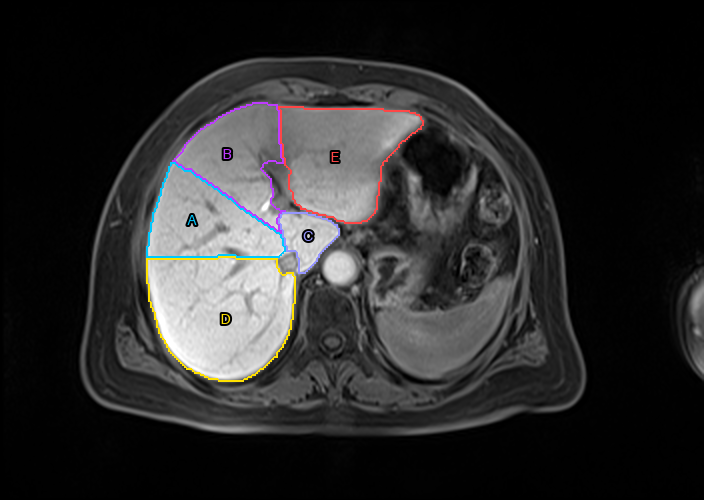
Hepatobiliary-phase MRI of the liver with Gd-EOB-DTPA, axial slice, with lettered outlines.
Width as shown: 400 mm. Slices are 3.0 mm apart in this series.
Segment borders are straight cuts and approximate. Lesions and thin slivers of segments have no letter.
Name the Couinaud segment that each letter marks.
A: S8
B: S4
C: S1
D: S7
E: S3